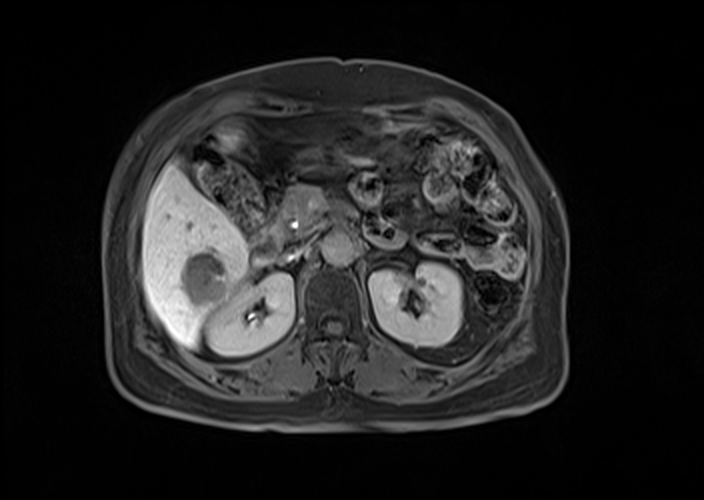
Gd-EOB-DTPA MRI, hepatobiliary phase, before liver resection, transverse slice.
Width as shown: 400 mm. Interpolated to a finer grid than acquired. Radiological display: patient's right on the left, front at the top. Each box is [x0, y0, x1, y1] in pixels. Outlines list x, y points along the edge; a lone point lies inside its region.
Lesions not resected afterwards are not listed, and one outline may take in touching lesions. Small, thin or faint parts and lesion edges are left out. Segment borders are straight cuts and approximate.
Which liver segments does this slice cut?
Couinaud segments V and VI.
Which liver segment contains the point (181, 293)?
Couinaud segment VI.
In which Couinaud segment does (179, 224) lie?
Couinaud segment V.
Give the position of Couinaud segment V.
[142, 164, 249, 259].
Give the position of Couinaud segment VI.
[144, 258, 249, 349].